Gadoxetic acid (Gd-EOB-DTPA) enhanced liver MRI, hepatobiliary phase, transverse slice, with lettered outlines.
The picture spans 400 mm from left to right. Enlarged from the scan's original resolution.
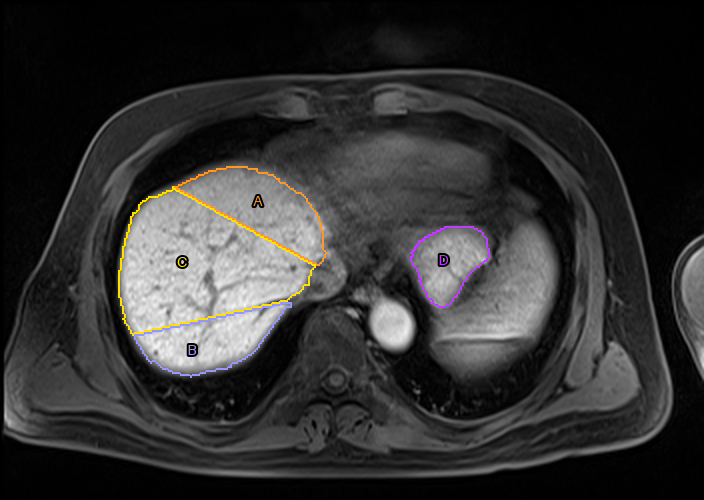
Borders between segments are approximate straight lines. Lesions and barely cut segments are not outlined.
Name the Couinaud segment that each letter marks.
A: segment IV
B: segment VII
C: segment VIII
D: segment II